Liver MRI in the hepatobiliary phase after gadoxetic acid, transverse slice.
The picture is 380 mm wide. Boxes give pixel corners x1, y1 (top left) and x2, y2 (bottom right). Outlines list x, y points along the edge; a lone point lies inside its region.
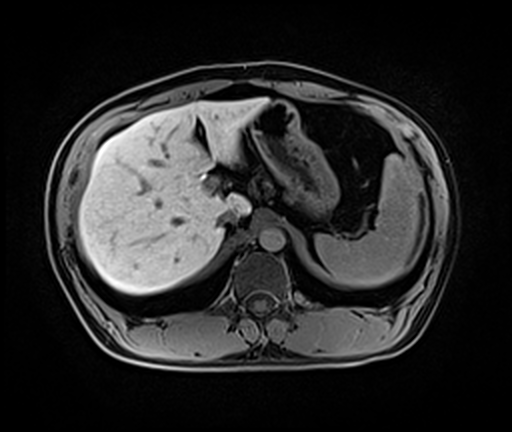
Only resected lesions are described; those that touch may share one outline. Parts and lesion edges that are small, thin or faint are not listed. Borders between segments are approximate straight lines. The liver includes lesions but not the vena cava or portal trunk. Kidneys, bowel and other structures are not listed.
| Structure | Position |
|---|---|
| liver | x1=80 y1=98 x2=267 y2=293 |
| spleen | outline 390,154 395,154 405,164 413,184 417,231 411,253 403,267 383,281 346,281 320,261 314,236 329,234 334,238 359,240 374,229 382,189 382,166 |
No resected lesion lies on this slice.